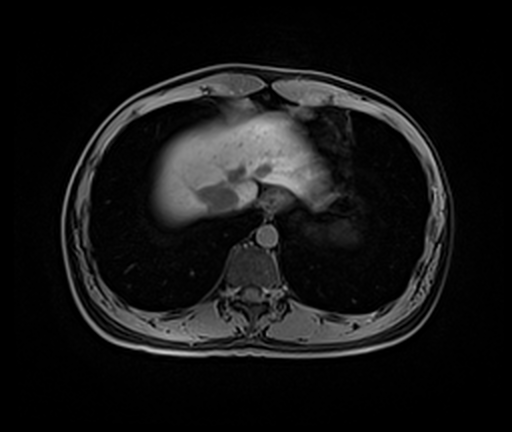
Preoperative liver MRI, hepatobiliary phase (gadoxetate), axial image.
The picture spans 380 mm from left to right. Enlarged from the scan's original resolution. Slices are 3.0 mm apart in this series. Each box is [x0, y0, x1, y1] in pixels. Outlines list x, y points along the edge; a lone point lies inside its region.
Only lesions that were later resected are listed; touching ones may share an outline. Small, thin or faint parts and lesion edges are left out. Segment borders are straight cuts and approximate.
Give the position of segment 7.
[158, 192, 205, 219].
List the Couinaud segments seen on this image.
Segments 1, 2, 4, 7 and 8.
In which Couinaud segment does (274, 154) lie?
Segment 2.
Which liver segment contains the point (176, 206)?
Segment 7.